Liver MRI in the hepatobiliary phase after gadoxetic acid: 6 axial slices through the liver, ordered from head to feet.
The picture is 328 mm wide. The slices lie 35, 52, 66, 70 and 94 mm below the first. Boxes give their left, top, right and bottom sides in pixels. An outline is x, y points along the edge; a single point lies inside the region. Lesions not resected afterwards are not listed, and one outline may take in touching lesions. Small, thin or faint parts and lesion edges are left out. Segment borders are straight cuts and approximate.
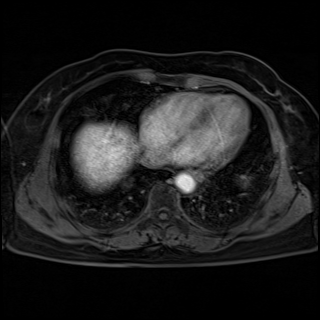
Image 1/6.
Shows segments 4, 7 and 8.
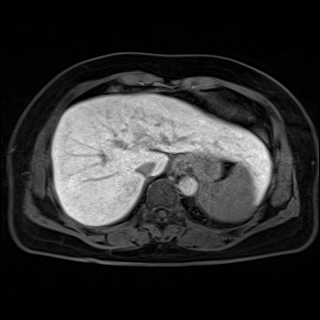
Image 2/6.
Shows segments 1, 2, 4, 7 and 8.
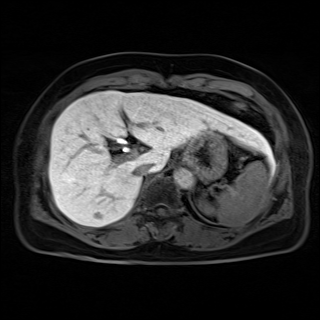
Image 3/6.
Shows segments 1, 3, 4, 5 and 6. Lesion at left=92, top=211, right=102, bottom=221, in segment 6, 12 mm across on this slice, hypointense relative to the liver.
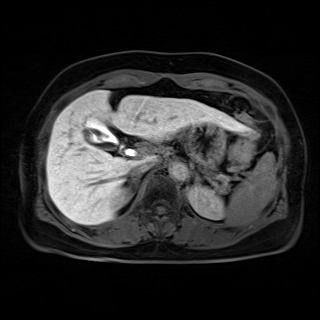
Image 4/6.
Shows segments 1, 3, 4, 5 and 6.
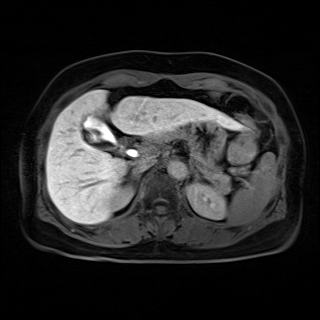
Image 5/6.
Shows segments 3, 4, 5 and 6.
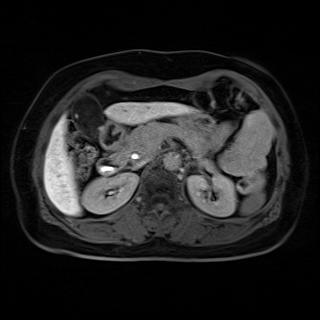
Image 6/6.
Shows segments 3, 5 and 6.
Impression: lesion in segment 6, up to 12 mm across; later resected. Pathology after resection: hepatocellular carcinoma. Non-tumoral liver on pathology: fibrosis or cirrhosis.